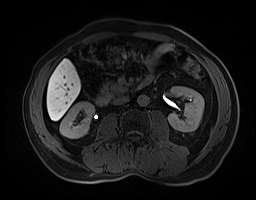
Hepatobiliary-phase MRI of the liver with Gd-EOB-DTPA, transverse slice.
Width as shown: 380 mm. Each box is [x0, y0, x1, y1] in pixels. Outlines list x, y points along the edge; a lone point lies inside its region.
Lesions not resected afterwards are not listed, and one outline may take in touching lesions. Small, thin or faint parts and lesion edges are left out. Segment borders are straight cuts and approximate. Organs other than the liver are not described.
Findings:
- Segment V: (65, 79)
- Segment VI: (57, 103)